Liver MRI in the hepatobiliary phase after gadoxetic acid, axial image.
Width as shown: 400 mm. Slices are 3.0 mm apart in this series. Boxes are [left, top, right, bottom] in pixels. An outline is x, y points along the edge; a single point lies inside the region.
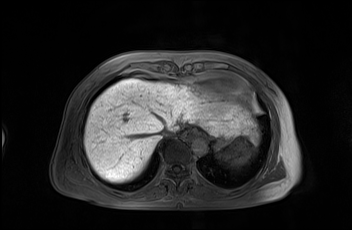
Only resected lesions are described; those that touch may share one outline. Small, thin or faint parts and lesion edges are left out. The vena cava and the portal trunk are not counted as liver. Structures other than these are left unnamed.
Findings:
- Liver: outline 129,78 185,86 207,102 234,108 244,119 230,133 213,133 200,123 188,119 177,120 178,127 176,129 171,129 164,123 157,132 161,138 156,142 139,172 127,179 109,180 100,176 89,160 85,144 85,126 95,99 112,84
- Spleen: outline 235,140 242,140 250,149 249,157 241,165 236,165 219,159 215,155 216,153 222,152 230,147
No lesion that was later resected is cut by this slice.